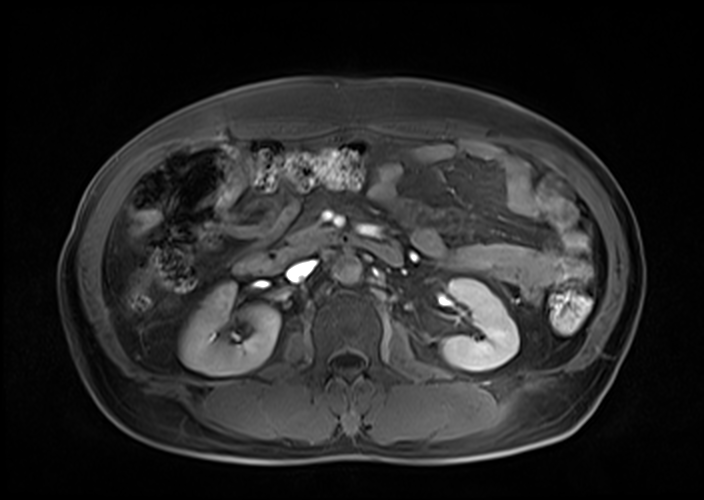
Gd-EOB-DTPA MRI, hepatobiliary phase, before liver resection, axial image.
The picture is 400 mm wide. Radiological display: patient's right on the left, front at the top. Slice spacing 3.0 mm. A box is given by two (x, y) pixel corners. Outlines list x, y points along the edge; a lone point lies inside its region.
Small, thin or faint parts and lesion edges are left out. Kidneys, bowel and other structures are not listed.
{"right paraspinal muscle group": "outline (238, 382) (305, 384) (318, 394) (339, 392) (347, 398) (347, 409) (339, 418) (333, 435) (319, 443) (287, 435) (260, 437) (222, 423) (210, 411) (212, 394) (222, 386)", "left paraspinal muscle group": "outline (398, 384) (481, 386) (495, 398) (497, 415) (485, 431) (463, 439) (430, 441) (426, 437) (380, 443) (360, 411) (358, 398) (372, 388) (391, 392)"}